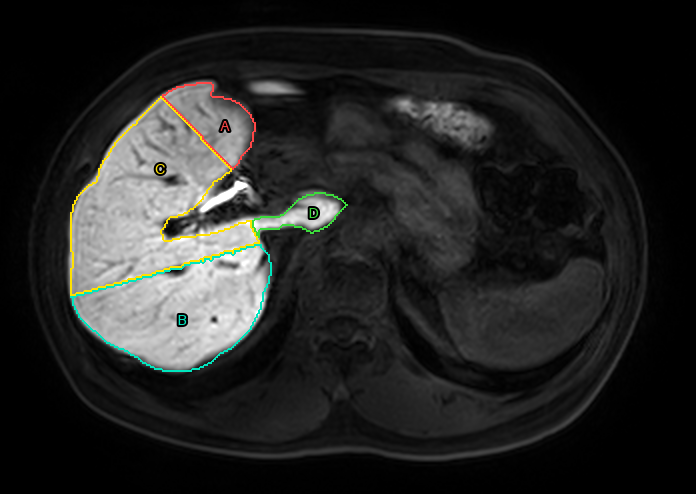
Preoperative liver MRI, hepatobiliary phase (gadoxetate), axial image, with lettered outlines.
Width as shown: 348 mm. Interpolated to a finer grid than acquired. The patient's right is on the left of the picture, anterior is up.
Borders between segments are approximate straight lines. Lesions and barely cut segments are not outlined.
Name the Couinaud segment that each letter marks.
A: S4
B: S6
C: S5
D: S1